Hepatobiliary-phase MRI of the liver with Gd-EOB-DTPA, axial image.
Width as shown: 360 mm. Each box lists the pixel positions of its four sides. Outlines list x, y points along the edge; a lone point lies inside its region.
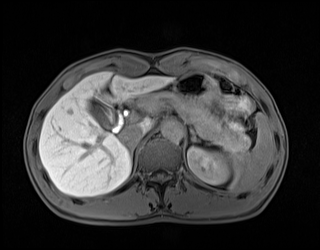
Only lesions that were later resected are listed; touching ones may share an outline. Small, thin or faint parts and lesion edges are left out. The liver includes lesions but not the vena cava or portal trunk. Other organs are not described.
The liver occupies outline (108, 71) (112, 73) (111, 79) (116, 74) (127, 79) (158, 74) (174, 76) (175, 79) (159, 89) (130, 100) (121, 100) (111, 106) (94, 97) (88, 101) (89, 113) (103, 129) (116, 136) (126, 147) (132, 166) (127, 178) (108, 192) (89, 197) (71, 196) (55, 186) (39, 156) (37, 145) (43, 120) (56, 101) (85, 77) and box left=138, top=116, right=154, bottom=133. The spleen occupies outline (259, 113) (263, 114) (270, 127) (272, 139) (270, 158) (259, 181) (244, 190) (233, 190) (230, 187) (230, 184) (235, 177) (234, 156) (237, 153) (247, 155) (252, 153) (258, 140) (258, 124) (256, 116). The hepatic lesion is seen at left=67, top=107, right=74, bottom=114, longest diameter 9 mm here, hypointense to the surrounding liver.